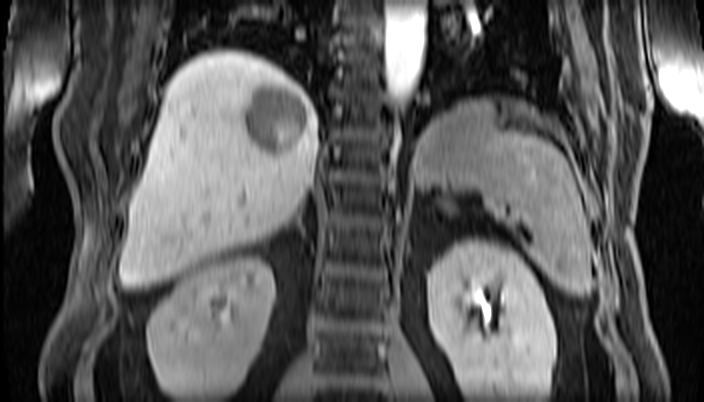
Gd-EOB-DTPA MRI, hepatobiliary phase, before liver resection, coronal reformat.
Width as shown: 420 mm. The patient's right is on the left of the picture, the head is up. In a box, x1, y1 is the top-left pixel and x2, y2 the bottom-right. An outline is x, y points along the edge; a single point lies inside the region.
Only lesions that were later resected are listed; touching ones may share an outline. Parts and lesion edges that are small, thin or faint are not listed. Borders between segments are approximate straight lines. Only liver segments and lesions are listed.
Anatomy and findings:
- S6: outline 146,166 313,166 313,174 311,184 287,219 260,240 229,245 216,255 181,265 173,275 165,275 153,285 122,285 118,267 128,239 128,207
- S7: outline 209,55 244,55 247,60 258,60 301,91 315,116 314,165 146,165 154,139 152,131 172,81 187,65 206,60
- Lesion: outline 259,80 278,80 280,85 288,85 305,106 303,134 295,137 295,149 287,150 284,155 267,155 246,139 246,126 242,119 244,106; in S7; longest diameter 47 mm here; darker than the surrounding parenchyma